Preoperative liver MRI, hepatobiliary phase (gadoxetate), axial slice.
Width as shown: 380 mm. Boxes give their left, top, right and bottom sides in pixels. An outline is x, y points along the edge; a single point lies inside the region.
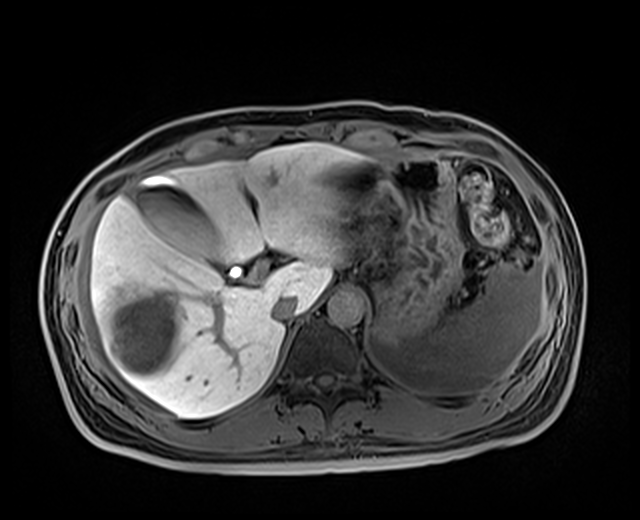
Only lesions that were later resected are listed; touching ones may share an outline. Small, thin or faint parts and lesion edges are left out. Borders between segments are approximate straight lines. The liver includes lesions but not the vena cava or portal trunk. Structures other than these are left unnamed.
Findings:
- Liver: outline (304, 142) (361, 156) (327, 176) (337, 198) (327, 222) (331, 277) (299, 313) (293, 297) (275, 300) (269, 315) (283, 337) (255, 393) (213, 415) (182, 417) (136, 387) (102, 341) (90, 287) (102, 216) (121, 198) (226, 286) (259, 290) (300, 258) (264, 241) (247, 259) (226, 259) (218, 228) (176, 172)
- Spleen: outline (500, 264) (515, 264) (521, 268) (521, 289) (513, 315) (483, 351) (455, 363) (422, 363) (404, 353) (404, 348) (416, 340) (427, 342) (432, 330) (441, 326) (448, 316) (465, 310) (480, 292) (487, 292) (490, 274)
- Hepatic lesion: outline (132, 276) (146, 284) (155, 282) (168, 290) (181, 290) (185, 297) (179, 303) (189, 312) (179, 332) (179, 339) (185, 344) (181, 357) (165, 375) (139, 381) (134, 381) (112, 361) (96, 325) (96, 308) (100, 300) (114, 284); located in segments V and VI; 62 mm across on this slice; hypointense relative to the liver